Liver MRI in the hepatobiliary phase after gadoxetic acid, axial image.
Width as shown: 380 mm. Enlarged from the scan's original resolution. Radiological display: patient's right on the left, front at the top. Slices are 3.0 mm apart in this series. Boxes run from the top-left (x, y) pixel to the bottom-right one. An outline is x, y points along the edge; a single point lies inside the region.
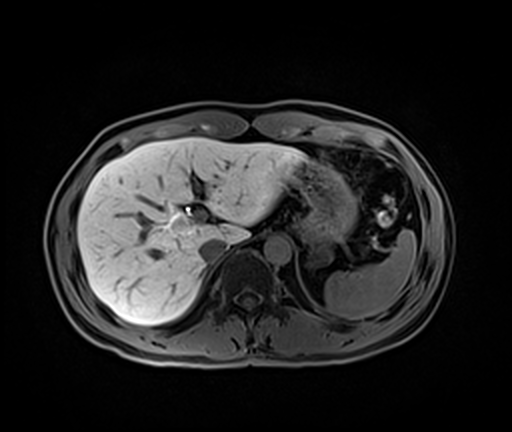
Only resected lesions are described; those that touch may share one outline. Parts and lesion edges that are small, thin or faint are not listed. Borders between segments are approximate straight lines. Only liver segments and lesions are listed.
On this slice:
- Couinaud segment I: (198, 222) to (249, 245)
- Couinaud segment III: (198, 138) to (307, 225)
- Couinaud segment IV: outline 178,138 197,138 199,175 193,171 189,174 193,199 189,203 178,205 179,213 176,213 157,191 118,158 129,154 142,144
- Couinaud segment VII: (82, 252) to (203, 325)
- Couinaud segment VIII: outline 112,160 119,160 128,170 141,178 161,196 178,218 199,232 199,237 203,240 199,246 199,253 80,251 78,214 82,200 94,176
No lesion that was later resected is cut by this slice.